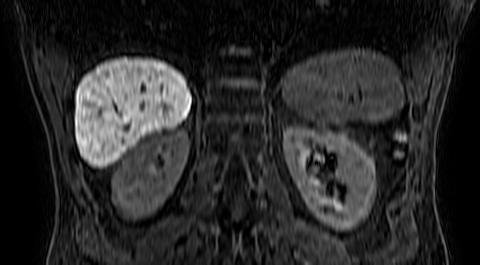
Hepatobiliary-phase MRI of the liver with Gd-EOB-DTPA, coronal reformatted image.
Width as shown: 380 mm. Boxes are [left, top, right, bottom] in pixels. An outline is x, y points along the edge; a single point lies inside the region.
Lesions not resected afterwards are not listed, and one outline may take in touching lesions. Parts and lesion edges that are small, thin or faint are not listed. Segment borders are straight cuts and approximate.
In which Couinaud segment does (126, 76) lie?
Segment VII (right posterior section, superior).
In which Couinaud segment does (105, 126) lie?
Segment VI (right posterior section, inferior).
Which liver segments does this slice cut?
Segments VI and VII.